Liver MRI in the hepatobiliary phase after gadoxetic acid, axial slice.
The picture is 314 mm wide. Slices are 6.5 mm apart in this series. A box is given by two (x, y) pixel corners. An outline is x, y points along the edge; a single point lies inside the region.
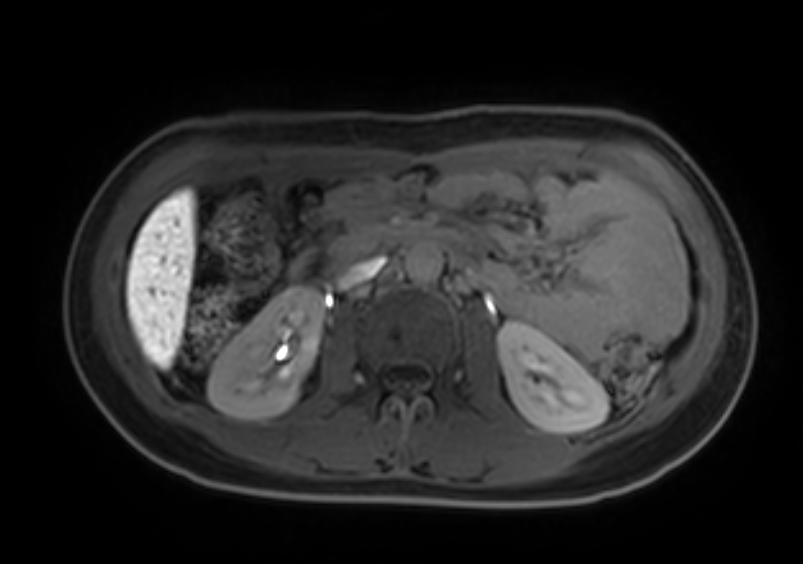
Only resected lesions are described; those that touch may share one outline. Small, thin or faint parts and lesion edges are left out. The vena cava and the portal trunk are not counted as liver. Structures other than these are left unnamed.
The liver is seen at (128, 194)-(193, 364). The spleen occupies outline (610, 175) (646, 191) (663, 210) (677, 238) (687, 276) (688, 320) (684, 330) (666, 338) (649, 336) (636, 314) (637, 240) (610, 201) (604, 183). Right paraspinal muscle group: (349, 441). Left paraspinal muscle group: (463, 445).